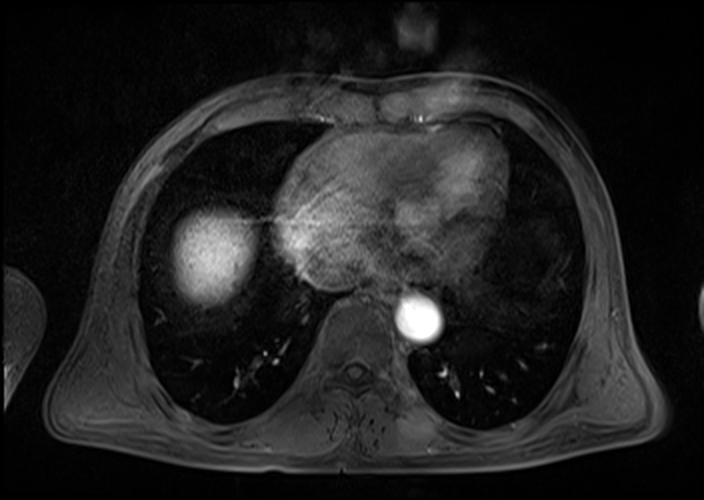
Liver MRI in the hepatobiliary phase after gadoxetic acid, axial image.
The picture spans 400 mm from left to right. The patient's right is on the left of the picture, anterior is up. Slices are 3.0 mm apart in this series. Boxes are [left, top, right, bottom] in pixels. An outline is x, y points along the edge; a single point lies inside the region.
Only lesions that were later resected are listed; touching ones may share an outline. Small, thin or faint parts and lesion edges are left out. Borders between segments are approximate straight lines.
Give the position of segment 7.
Outline 236,278 243,279 227,297 211,303 194,303 182,295 190,290 199,290.
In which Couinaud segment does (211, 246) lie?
Segment 8.
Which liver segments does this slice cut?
Segments 7 and 8.
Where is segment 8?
[172, 210, 255, 293].